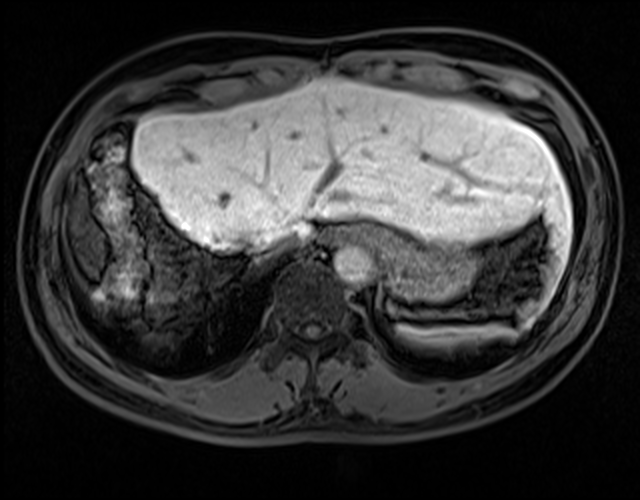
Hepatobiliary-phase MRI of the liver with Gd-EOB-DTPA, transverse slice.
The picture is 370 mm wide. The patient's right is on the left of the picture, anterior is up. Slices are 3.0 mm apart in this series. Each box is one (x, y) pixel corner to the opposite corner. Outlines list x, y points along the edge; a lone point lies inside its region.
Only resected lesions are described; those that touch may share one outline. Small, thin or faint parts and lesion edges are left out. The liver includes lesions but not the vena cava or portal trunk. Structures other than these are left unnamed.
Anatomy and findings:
- Liver: outline 322,78 461,102 529,128 549,146 567,192 571,239 565,261 556,251 545,205 527,221 501,233 469,239 424,235 373,215 354,213 310,217 313,231 307,239 284,231 261,243 212,247 178,227 134,169 134,136 150,116 219,112 279,96